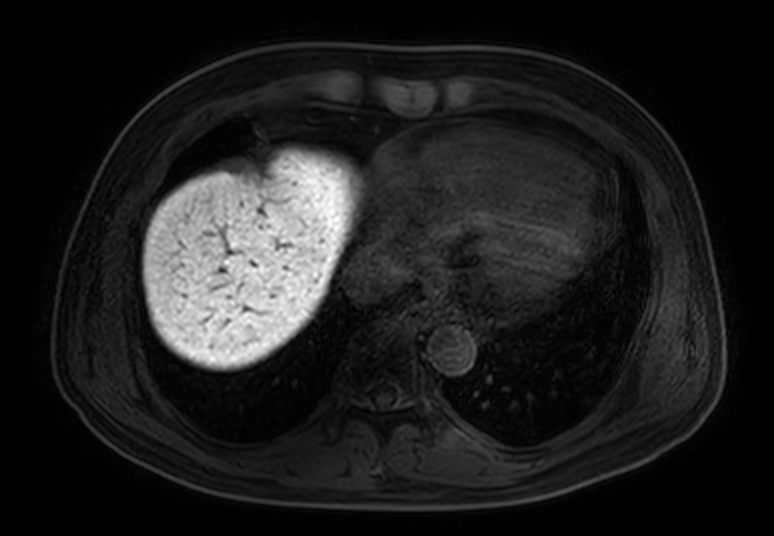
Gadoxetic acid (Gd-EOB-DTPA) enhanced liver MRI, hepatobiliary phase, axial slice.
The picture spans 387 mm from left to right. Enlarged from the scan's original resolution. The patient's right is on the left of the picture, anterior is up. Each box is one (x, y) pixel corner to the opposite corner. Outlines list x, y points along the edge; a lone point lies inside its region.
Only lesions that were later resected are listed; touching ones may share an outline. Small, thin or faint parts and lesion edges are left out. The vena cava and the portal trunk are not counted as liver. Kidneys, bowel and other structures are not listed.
The liver lies at (142, 146) to (371, 367).
This slice passes through no resected lesion.